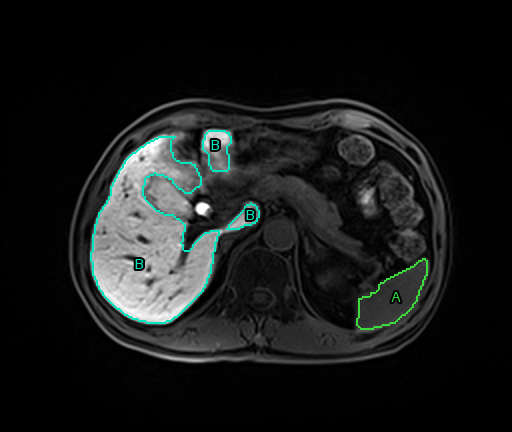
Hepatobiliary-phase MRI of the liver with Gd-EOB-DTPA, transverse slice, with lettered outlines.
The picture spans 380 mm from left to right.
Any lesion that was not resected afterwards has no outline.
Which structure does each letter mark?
A: spleen
B: liver